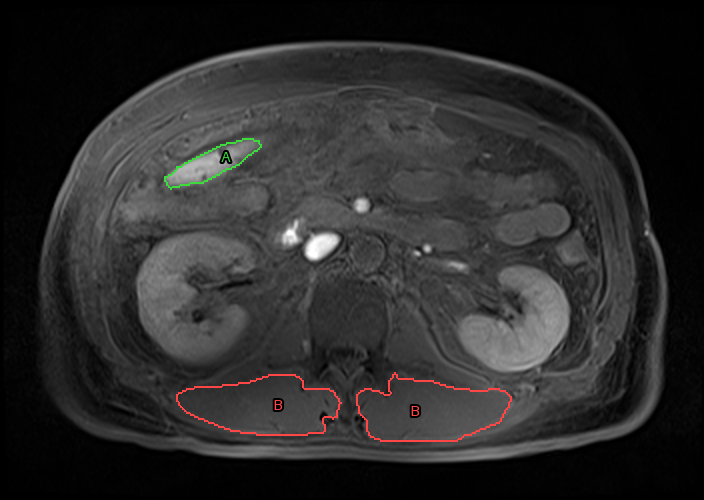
Gadoxetic acid (Gd-EOB-DTPA) enhanced liver MRI, hepatobiliary phase, axial image, with regions outlined and lettered.
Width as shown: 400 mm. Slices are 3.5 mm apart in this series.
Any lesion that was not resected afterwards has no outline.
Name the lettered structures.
A: liver
B: paraspinal muscle group